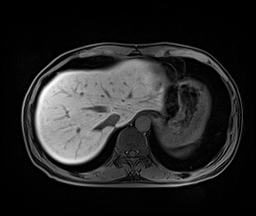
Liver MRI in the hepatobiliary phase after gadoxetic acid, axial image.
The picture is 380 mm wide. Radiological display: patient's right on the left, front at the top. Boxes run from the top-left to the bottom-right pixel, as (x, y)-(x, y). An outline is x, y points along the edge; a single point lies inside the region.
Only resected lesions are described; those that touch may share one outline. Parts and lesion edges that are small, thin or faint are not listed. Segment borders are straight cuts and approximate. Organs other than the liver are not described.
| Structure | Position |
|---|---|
| segment I (caudate lobe) | (125, 116) |
| segment II (left lateral section, superior) | (134, 85) |
| segment IV (left medial section) | (89, 86) |
| segment VII (right posterior section, superior) | (79, 147) |
| segment VIII (right anterior section, superior) | (57, 114) |
This slice passes through no resected lesion.